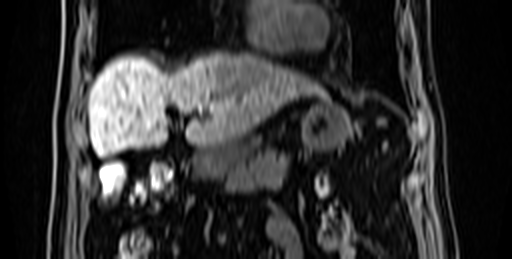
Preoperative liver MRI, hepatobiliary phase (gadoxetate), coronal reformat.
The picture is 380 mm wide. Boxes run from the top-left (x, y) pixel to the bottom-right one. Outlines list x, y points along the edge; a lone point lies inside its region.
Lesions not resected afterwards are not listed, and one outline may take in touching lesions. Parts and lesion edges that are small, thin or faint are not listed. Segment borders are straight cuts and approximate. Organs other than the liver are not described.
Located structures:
- Segment II: (241, 80)
- Segment III: (220, 125)
- Segment IV: (128, 103)
- Lesion: (214, 57) to (267, 92); located in segment II; measuring 40 mm on this slice